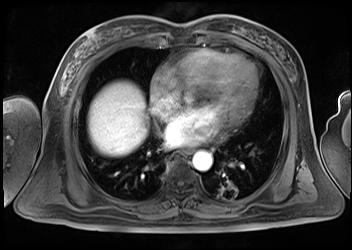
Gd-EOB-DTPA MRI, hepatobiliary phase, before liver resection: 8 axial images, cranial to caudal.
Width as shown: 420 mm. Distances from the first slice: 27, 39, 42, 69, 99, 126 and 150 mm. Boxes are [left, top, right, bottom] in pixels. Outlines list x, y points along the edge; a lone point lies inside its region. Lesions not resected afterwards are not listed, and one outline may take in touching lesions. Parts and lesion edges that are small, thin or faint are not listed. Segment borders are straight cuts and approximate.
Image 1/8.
Shows segments IV, VII and VIII.
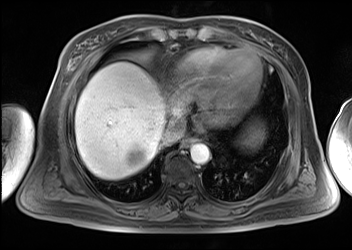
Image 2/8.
Shows segments IV, VII and VIII. Lesion at [127, 148, 146, 165], in segment VII, 24 mm across on this slice, darker than the surrounding parenchyma.
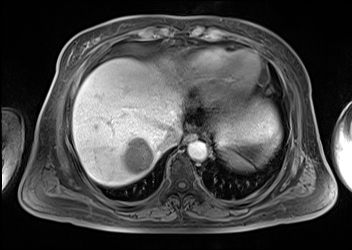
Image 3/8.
Shows segments II, IV, VII and VIII. Lesion at [120, 137, 153, 174], located in segment VII with extension into segment VIII, longest diameter 47 mm here, hypointense relative to the liver.
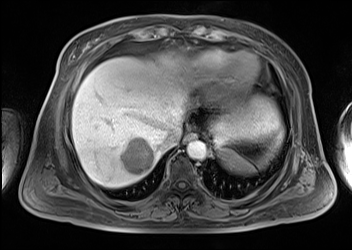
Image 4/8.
Shows segments II, IV, VII and VIII. Lesion at [120, 136, 155, 175], lying in segment VII, extending into segment VIII, longest diameter 48 mm here, hypointense relative to the liver.
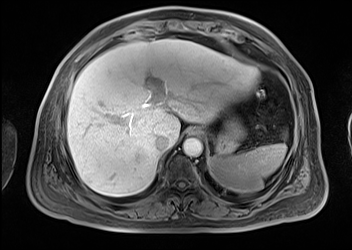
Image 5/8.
Shows segments I, II, IV, VII and VIII.
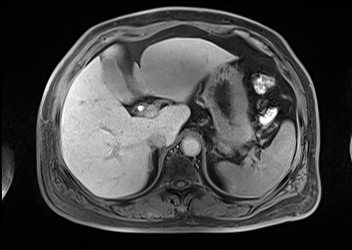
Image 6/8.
Shows segments I, III, IV, V and VI.
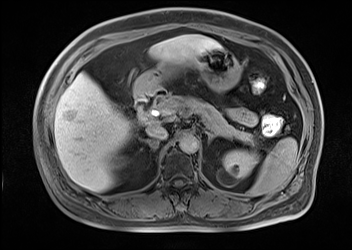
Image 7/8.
Shows segments III, V and VI.
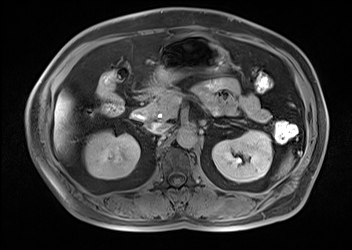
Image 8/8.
Shows the liver.
Overall: lesion in segment VII with extension into segment VIII, up to 48 mm across; later resected.